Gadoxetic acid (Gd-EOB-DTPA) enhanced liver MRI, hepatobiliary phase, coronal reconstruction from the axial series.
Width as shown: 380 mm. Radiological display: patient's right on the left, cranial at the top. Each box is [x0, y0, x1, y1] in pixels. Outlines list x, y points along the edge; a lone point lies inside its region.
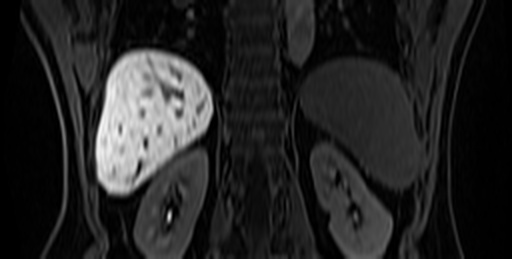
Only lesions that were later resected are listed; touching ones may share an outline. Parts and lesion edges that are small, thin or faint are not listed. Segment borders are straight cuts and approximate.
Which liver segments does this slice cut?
S6 and S7.
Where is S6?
Outline 103,113 211,113 211,116 207,128 198,137 194,137 182,149 176,149 135,189 131,189 129,193 108,193 98,176 96,164 96,138.
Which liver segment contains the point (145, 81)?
S7.
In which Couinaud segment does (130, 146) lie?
S6.